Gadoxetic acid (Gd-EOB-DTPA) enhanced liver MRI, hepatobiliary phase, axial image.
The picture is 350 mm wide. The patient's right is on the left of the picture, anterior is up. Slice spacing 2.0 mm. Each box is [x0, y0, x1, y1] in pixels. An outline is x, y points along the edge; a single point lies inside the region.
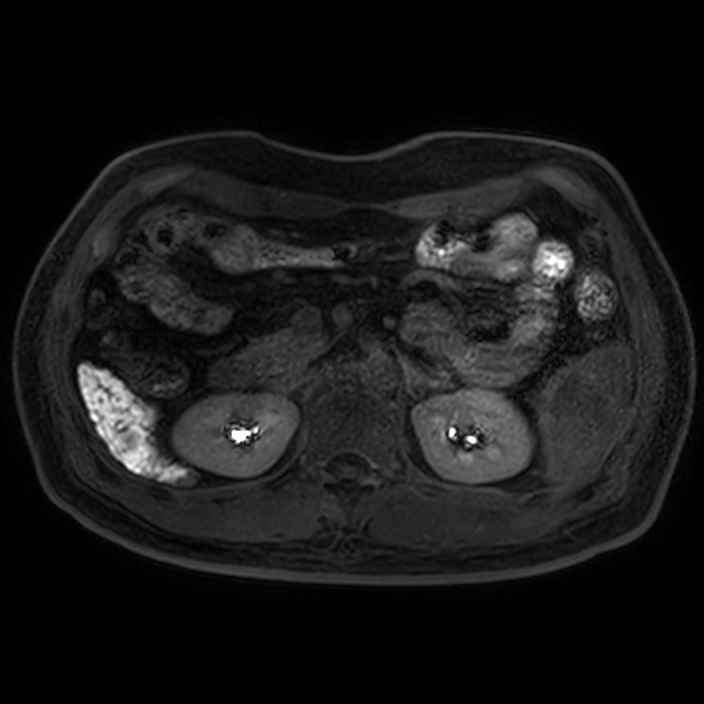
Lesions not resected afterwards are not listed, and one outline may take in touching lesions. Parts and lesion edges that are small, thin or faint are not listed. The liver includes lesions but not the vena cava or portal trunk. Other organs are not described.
{"liver": "outline 82,366 117,378 142,406 157,416 151,428 155,449 172,466 199,473 185,481 174,481 163,475 150,477 128,471 112,446 100,437 96,420 86,409 80,385", "spleen": "outline 598,348 623,348 625,354 623,395 619,396 611,433 607,434 605,449 598,451 577,477 554,479 544,461 544,416 548,415 562,380", "right back muscle group (paraspinal)": "outline 294,482 339,498 343,521 328,527 326,516 320,515 317,521 321,527 313,535 234,537 178,525 164,513 170,502 237,504 246,494 267,492 275,496", "left back muscle group (paraspinal)": "outline 408,484 424,496 524,508 551,506 555,519 537,535 503,543 408,547 380,541 356,517 356,508 366,492 375,496"}
No lesion that was later resected is cut by this slice.